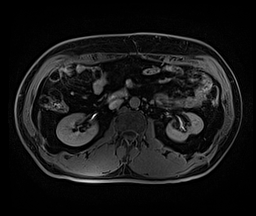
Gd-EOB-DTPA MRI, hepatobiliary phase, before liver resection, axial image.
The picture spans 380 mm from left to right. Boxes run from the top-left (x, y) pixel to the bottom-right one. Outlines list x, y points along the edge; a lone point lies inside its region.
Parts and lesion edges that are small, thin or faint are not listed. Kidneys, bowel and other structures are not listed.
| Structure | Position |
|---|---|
| right paraspinal muscle group | (66, 144) to (125, 173) |
| left paraspinal muscle group | (129, 144) to (185, 176) |